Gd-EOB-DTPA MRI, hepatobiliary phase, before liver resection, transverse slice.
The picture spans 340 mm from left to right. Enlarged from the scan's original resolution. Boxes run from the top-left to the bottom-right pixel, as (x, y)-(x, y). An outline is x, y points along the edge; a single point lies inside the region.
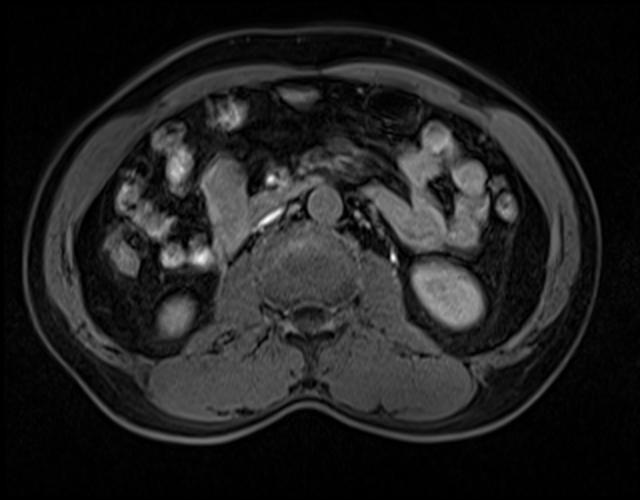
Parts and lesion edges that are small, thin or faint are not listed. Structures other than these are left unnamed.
The right paraspinal muscle group (erector spinae) lies at (150, 332)-(305, 419). Left paraspinal muscle group (erector spinae): (320, 328)-(471, 417).